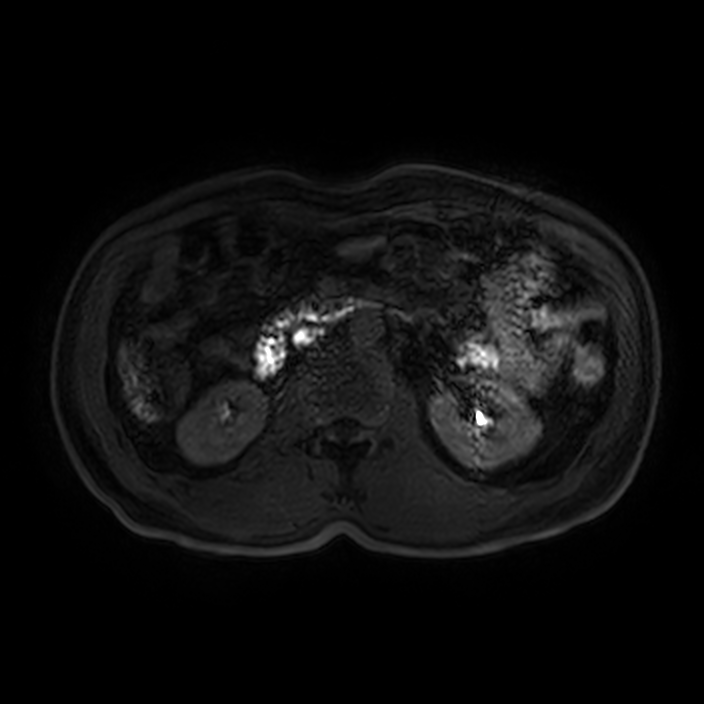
Gadoxetic acid (Gd-EOB-DTPA) enhanced liver MRI, hepatobiliary phase, axial slice.
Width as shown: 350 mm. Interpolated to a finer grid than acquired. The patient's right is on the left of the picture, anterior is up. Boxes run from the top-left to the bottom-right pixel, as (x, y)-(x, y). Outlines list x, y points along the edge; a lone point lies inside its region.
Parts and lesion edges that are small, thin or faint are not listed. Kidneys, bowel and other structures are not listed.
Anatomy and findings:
- Right back muscle group (paraspinal): outline (296, 452) (307, 452) (316, 460) (331, 460) (337, 468) (337, 481) (325, 488) (331, 505) (313, 521) (281, 531) (240, 531) (220, 525) (194, 509) (194, 494) (249, 482) (252, 474) (272, 460)
- Left back muscle group (paraspinal): outline (392, 450) (409, 450) (454, 480) (503, 492) (511, 505) (499, 519) (471, 531) (452, 533) (451, 537) (404, 537) (384, 531) (364, 513) (366, 490) (360, 472) (366, 458) (383, 458)